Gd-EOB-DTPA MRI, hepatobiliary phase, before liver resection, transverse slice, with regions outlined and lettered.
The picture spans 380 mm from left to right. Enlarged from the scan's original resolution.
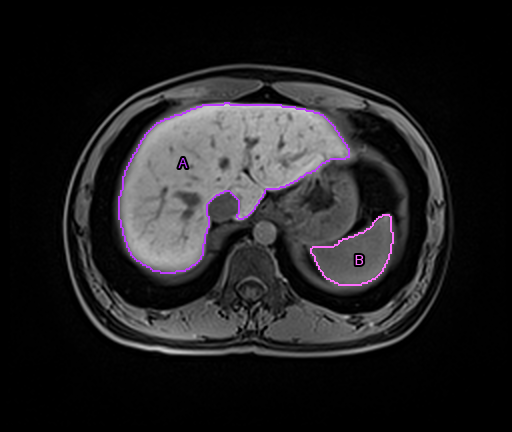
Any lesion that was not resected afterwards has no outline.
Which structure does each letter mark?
A: liver
B: spleen